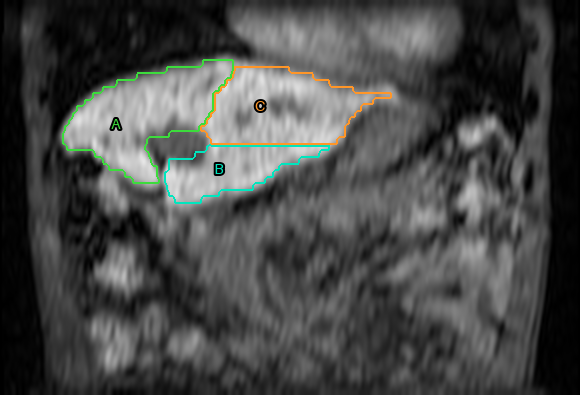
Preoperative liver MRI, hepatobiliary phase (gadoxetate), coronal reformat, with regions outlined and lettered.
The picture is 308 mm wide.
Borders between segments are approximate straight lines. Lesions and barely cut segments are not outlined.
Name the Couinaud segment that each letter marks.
A: segment IV (left medial section)
B: segment III (left lateral section, inferior)
C: segment II (left lateral section, superior)